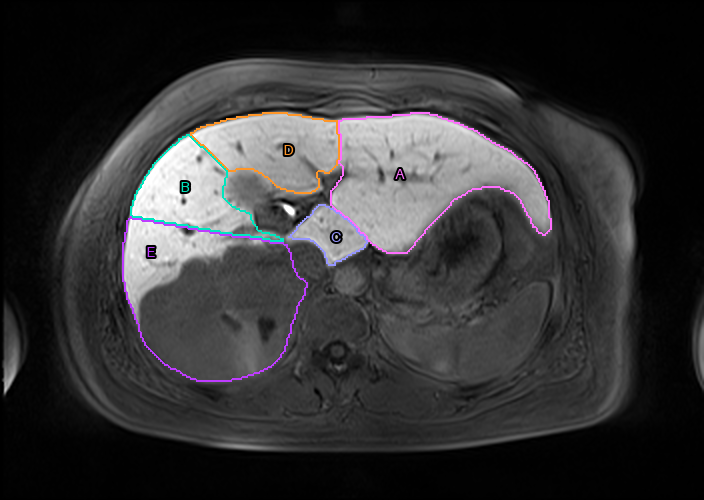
Gadoxetic acid (Gd-EOB-DTPA) enhanced liver MRI, hepatobiliary phase, axial image, with lettered outlines.
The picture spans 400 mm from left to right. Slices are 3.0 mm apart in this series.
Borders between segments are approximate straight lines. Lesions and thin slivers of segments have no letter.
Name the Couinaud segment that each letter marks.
A: segment III
B: segment V
C: segment I
D: segment IV
E: segment VI